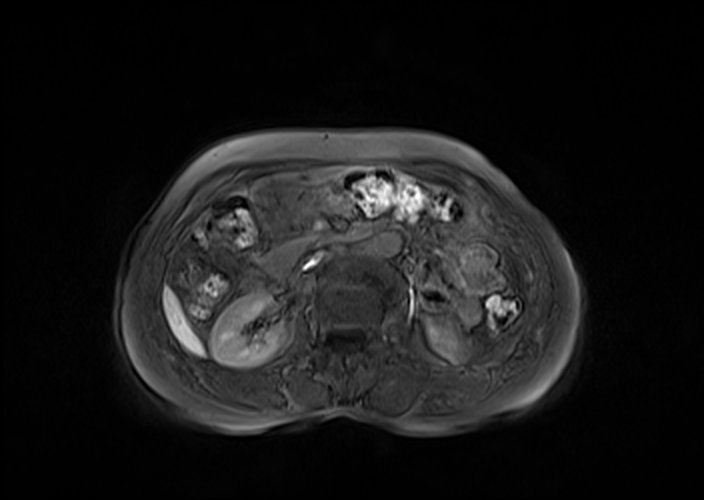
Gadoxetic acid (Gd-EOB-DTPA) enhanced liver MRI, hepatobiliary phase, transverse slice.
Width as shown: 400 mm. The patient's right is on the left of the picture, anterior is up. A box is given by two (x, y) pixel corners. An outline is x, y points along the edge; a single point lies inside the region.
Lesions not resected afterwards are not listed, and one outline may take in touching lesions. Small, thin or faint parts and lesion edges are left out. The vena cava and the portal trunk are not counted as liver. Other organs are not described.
{"liver": "outline (166, 286) (175, 294) (175, 297) (181, 306) (185, 323) (199, 338) (201, 347) (203, 348) (203, 355) (194, 355) (192, 350) (189, 347) (186, 347) (174, 335) (174, 332) (170, 327) (170, 322) (166, 317) (166, 312) (164, 311) (164, 288)", "right paraspinal muscle group (erector spinae)": "(259, 392)", "left paraspinal muscle group (erector spinae)": "(393, 384)"}
This slice passes through no resected lesion.